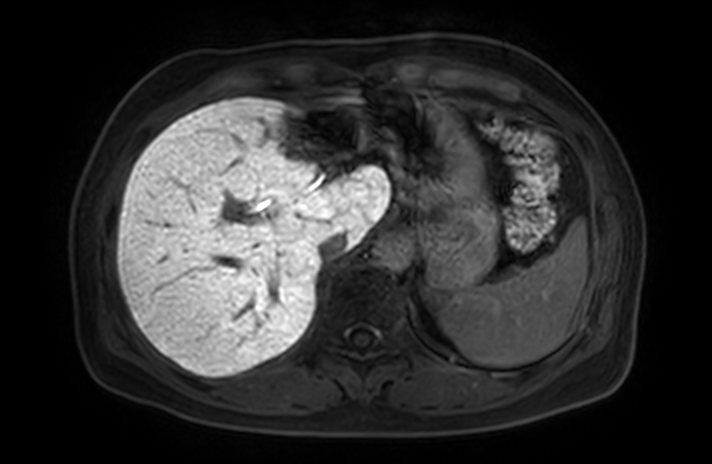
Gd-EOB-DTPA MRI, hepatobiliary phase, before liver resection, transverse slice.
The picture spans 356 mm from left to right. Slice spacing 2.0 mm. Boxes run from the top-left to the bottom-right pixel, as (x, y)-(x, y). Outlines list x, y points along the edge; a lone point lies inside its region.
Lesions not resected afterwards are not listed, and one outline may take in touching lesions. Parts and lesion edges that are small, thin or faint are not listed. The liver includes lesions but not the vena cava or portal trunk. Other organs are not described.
The liver lies at (118, 98)-(389, 375). The spleen occupies outline (572, 224) (583, 224) (585, 230) (585, 281) (575, 317) (553, 345) (513, 363) (486, 363) (460, 351) (458, 342) (442, 329) (430, 294) (489, 288) (525, 276) (560, 247).